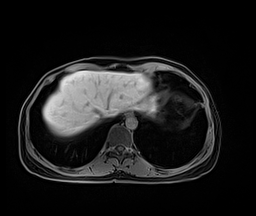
Preoperative liver MRI, hepatobiliary phase (gadoxetate), axial slice.
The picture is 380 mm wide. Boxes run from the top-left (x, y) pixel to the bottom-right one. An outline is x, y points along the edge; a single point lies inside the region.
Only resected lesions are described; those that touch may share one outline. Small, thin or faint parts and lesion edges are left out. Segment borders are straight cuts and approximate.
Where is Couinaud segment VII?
Outline 92,122 93,122 88,126 72,134 62,135 61,134 58,134 54,131 56,130 66,130.
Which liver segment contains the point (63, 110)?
Couinaud segment VIII.
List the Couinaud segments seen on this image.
Couinaud segments II, IV, VII and VIII.